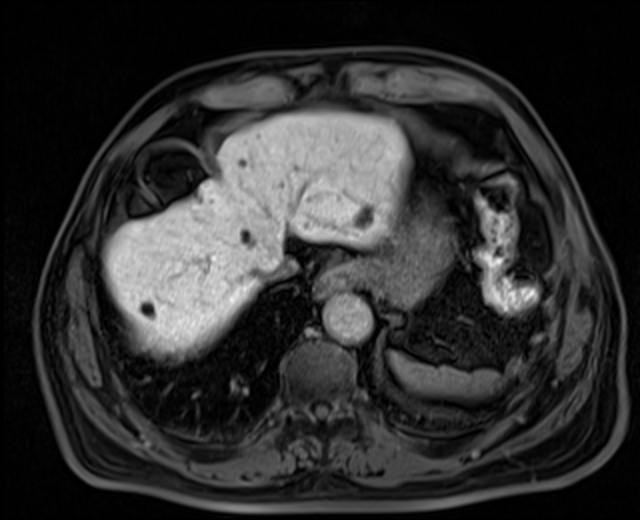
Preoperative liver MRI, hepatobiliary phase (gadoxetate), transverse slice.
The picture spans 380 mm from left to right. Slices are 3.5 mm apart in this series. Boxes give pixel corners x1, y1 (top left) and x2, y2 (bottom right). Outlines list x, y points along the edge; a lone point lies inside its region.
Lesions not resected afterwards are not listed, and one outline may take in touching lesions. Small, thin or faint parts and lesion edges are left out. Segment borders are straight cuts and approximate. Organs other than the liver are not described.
{"segment II (left lateral section, superior)": "x1=292 y1=108 x2=409 y2=249", "segment IV (left medial section)": "outline 296,108 301,108 301,125 291,233 277,265 269,271 256,271 164,210 214,179 218,173 216,152 236,128", "segment VII (right posterior section, superior)": "outline 248,278 255,278 255,283 247,299 203,337 181,345 162,345 144,339 136,331 138,326 150,320", "segment VIII (right anterior section, superior)": "outline 158,212 165,212 259,273 134,327 104,283 106,258 112,238 128,222 149,218"}
No resected lesion lies on this slice.